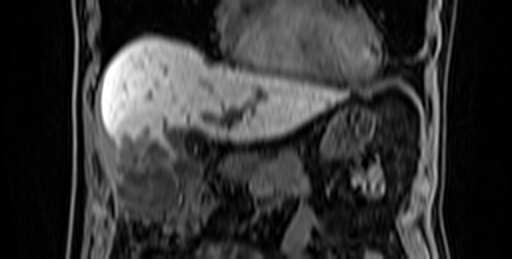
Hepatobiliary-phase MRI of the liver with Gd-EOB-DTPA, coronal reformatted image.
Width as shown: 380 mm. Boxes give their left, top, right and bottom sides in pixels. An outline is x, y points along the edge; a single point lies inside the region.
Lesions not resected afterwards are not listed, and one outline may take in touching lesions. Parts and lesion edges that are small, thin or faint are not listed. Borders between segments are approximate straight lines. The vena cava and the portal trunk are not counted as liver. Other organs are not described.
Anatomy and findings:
- Liver: outline (143, 32) (190, 40) (185, 47) (213, 69) (316, 81) (347, 95) (286, 137) (266, 141) (231, 145) (206, 128) (167, 128) (161, 136) (179, 142) (179, 156) (199, 176) (187, 179) (191, 189) (166, 218) (133, 218) (114, 205) (118, 187) (110, 175) (118, 150) (104, 136) (100, 78) (110, 53)
- Hepatic lesion: outline (116, 130) (127, 130) (131, 138) (149, 134) (151, 142) (161, 142) (167, 150) (169, 156) (163, 160) (175, 171) (181, 193) (166, 218) (133, 218) (132, 211) (116, 201) (122, 189) (110, 176) (122, 152); in segment V; measuring 75 mm on this slice; darker than the surrounding parenchyma